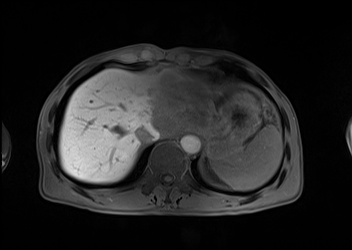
Gd-EOB-DTPA MRI, hepatobiliary phase, before liver resection, axial slice.
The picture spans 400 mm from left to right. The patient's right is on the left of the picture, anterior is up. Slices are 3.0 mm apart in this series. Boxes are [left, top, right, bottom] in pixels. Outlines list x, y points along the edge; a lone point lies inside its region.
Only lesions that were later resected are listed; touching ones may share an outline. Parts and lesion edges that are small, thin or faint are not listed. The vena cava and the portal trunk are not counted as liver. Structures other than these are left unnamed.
{"liver": "[60, 69, 211, 183]", "spleen": "[212, 127, 280, 188]", "lesion": "[147, 70, 210, 135]; 80 mm across on this slice; hypointense to the surrounding liver"}